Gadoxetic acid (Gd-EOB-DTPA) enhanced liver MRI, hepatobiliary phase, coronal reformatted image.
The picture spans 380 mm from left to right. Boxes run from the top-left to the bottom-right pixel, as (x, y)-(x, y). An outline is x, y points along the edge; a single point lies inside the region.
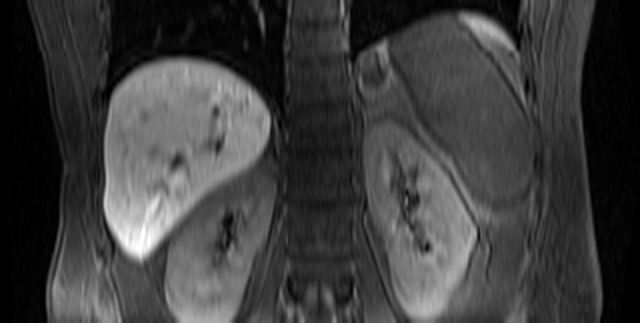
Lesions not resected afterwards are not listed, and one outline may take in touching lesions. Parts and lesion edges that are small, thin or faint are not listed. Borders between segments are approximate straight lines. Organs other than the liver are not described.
Couinaud segment VI occupies outline (265, 112) (269, 119) (267, 137) (253, 162) (197, 199) (141, 260) (129, 255) (108, 224) (104, 208) (104, 139) (110, 113). Couinaud segment VII is seen at outline (150, 62) (215, 62) (217, 67) (246, 82) (261, 98) (265, 111) (110, 112) (110, 103) (120, 83) (141, 67) (148, 67).
No lesion that was later resected is cut by this slice.